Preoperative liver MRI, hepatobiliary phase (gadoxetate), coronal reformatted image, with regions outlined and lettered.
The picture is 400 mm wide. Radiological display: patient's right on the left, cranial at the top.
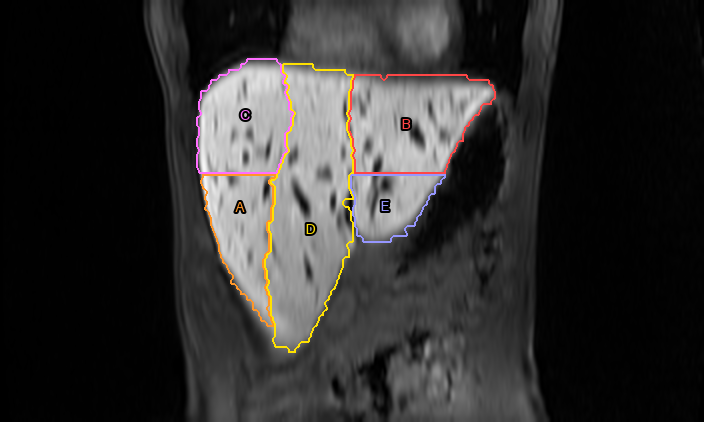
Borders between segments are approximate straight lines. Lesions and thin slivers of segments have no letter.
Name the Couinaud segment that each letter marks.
A: segment 5
B: segment 2
C: segment 8
D: segment 4
E: segment 3